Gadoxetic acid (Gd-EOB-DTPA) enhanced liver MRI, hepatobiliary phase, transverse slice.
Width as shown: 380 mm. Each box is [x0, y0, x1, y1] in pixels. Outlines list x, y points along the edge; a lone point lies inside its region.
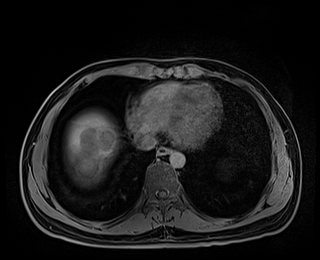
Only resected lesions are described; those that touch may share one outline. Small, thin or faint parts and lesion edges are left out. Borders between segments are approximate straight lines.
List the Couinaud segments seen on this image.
S4, S7 and S8.
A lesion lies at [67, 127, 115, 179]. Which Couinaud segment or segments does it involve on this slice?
S8 with extension into S7.
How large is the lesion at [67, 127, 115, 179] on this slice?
About 67 mm.
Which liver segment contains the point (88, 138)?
S8.
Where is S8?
Outline 87,114 91,115 109,127 115,134 114,147 108,155 70,163 67,157 68,135 70,128 74,121.
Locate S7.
Outline 104,156 108,156 102,165 102,167 94,177 89,179 79,176 76,172 75,168 71,165 71,163 74,162.
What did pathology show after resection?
Hepatocellular carcinoma.